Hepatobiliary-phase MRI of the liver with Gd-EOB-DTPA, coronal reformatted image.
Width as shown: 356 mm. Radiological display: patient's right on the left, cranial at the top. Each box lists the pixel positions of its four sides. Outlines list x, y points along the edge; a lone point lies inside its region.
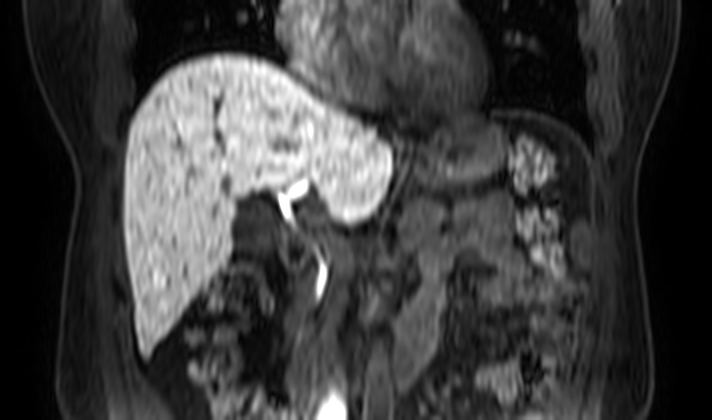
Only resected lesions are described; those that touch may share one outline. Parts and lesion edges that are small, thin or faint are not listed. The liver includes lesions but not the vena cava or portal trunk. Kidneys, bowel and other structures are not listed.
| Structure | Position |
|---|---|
| liver | outline (213, 52) (238, 52) (264, 60) (319, 104) (340, 112) (357, 128) (372, 132) (391, 153) (391, 174) (375, 210) (354, 223) (337, 219) (314, 183) (265, 183) (237, 199) (231, 221) (231, 250) (223, 266) (197, 289) (151, 350) (143, 351) (138, 342) (124, 238) (128, 137) (138, 109) (158, 81) (179, 64) |
| spleen | left=570, top=228, right=593, bottom=267 |
No lesion that was later resected is cut by this slice.